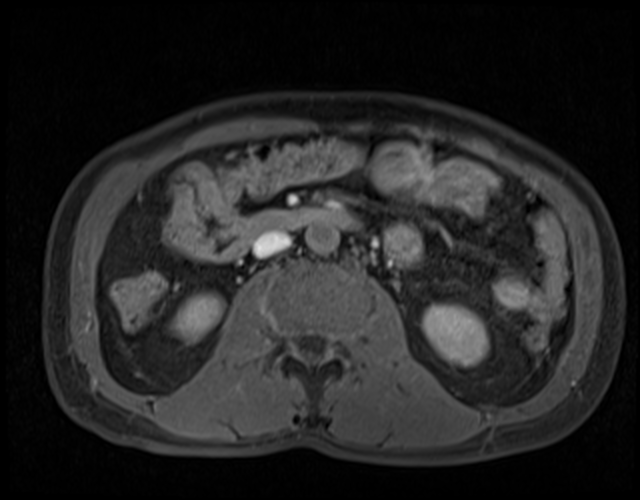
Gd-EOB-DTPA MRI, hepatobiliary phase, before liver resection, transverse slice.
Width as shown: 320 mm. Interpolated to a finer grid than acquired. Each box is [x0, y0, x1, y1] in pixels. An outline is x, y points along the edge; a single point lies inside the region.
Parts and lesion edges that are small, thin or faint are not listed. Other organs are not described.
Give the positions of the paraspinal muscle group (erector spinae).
The right paraspinal muscle group (erector spinae) is seen at [158, 376, 303, 435]. The left paraspinal muscle group (erector spinae) is seen at [324, 378, 477, 443].